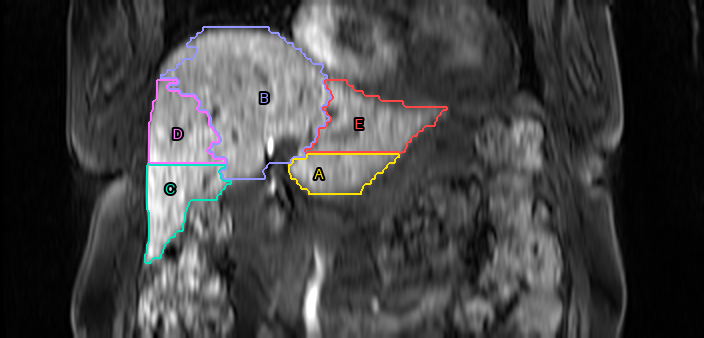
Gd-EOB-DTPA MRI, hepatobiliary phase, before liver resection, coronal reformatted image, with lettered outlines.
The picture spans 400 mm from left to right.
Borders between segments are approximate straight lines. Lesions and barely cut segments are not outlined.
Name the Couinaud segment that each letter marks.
A: segment III (left lateral section, inferior)
B: segment IV (left medial section)
C: segment V (right anterior section, inferior)
D: segment VIII (right anterior section, superior)
E: segment II (left lateral section, superior)